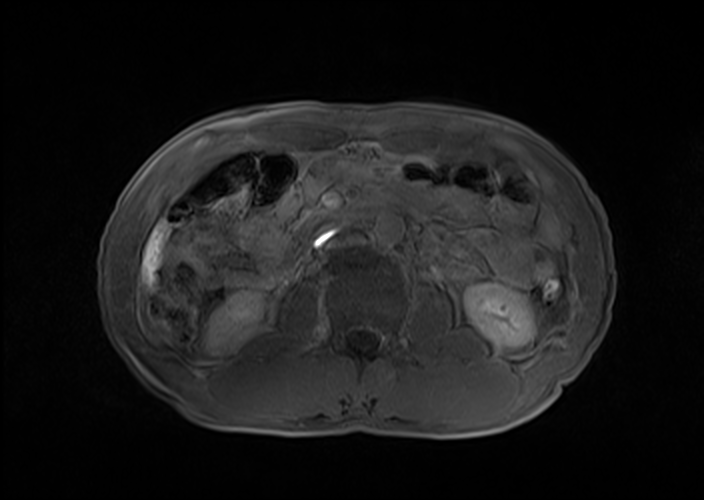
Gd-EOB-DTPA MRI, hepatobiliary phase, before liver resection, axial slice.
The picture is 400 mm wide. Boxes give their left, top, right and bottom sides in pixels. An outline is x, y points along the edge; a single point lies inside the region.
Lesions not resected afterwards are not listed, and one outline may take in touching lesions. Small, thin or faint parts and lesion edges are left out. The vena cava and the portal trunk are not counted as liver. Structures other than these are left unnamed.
Liver: outline (162, 218) (165, 218) (167, 222) (169, 237) (163, 242) (161, 248) (161, 257) (159, 258) (159, 267) (155, 270) (153, 289) (148, 289) (142, 279) (142, 252) (148, 243) (148, 238) (154, 226) (161, 222). The right back muscle group (paraspinal) is seen at (296, 388). Left back muscle group (paraspinal): left=362, top=360, right=511, bottom=421.